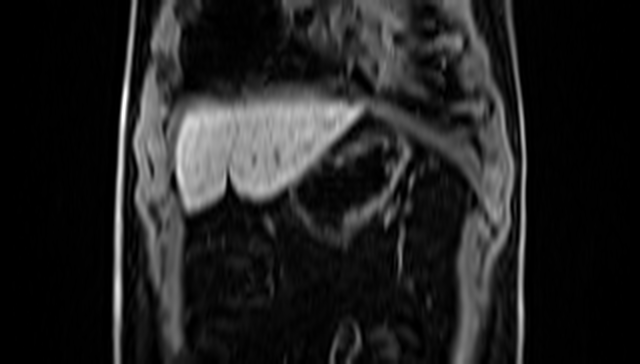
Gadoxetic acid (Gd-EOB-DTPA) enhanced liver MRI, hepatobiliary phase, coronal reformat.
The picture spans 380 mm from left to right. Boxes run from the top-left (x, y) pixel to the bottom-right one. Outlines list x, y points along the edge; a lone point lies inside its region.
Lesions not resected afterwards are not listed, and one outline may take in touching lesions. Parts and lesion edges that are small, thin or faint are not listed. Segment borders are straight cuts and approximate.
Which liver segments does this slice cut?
S2, S3 and S4.
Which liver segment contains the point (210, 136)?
S4.